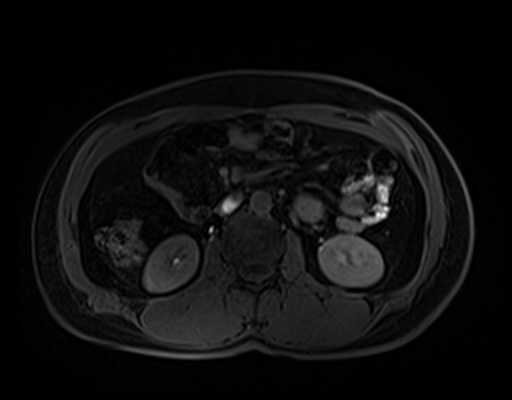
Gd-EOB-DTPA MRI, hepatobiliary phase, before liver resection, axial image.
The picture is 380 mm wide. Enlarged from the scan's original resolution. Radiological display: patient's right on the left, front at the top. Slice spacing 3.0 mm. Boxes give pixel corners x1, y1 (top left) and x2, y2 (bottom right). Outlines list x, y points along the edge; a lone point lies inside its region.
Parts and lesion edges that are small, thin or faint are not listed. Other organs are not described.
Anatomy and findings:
- Right paraspinal musculature: x1=142 y1=290 x2=255 y2=343
- Left paraspinal musculature: x1=258 y1=288 x2=369 y2=341